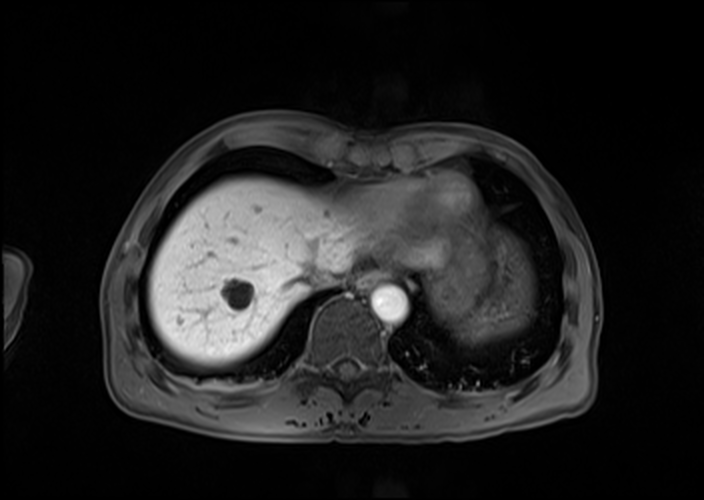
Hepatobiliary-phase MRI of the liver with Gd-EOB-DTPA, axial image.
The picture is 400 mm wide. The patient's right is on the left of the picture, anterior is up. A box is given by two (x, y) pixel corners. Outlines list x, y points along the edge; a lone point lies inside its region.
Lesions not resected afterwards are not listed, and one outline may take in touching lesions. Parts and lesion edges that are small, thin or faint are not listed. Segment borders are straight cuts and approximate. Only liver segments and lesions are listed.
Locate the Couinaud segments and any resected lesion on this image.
Couinaud segment II occupies outline (322, 206) (349, 210) (359, 220) (359, 243) (341, 269) (330, 269) (318, 263). Couinaud segment IV occupies outline (246, 178) (271, 178) (291, 184) (321, 204) (317, 261) (306, 263) (300, 269) (192, 203) (220, 182). Couinaud segment VII: outline (296, 282) (307, 284) (305, 297) (301, 301) (294, 301) (287, 308) (279, 323) (261, 343) (247, 353) (227, 361) (200, 361) (184, 357) (164, 341) (156, 327). Couinaud segment VIII occupies outline (190, 204) (299, 268) (301, 273) (295, 283) (272, 287) (156, 325) (150, 301) (152, 270) (166, 236).
No lesion that was later resected is cut by this slice.